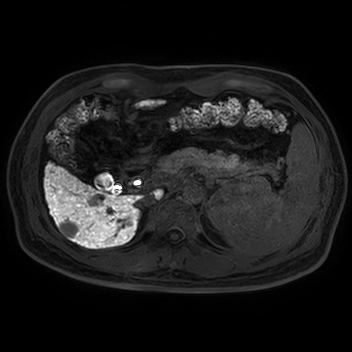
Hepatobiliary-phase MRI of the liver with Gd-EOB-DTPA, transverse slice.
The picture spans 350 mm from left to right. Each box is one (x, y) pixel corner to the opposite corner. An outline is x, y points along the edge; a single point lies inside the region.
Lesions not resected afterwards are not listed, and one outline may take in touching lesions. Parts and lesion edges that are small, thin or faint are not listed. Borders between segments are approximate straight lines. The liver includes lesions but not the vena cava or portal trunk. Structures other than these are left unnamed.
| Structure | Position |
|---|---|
| liver | outline 48,164 62,168 94,191 116,197 143,196 137,198 131,205 140,213 137,219 137,228 133,235 123,244 112,247 90,247 65,238 59,231 45,196 44,178 45,168 and outline 146,100 151,100 152,101 162,101 162,102 161,103 157,103 156,104 153,104 152,105 140,105 140,103 142,101 145,101 |
| spleen | outline 298,124 305,125 315,151 317,189 311,212 294,238 267,253 253,253 236,247 216,227 212,211 219,205 247,201 263,193 280,195 287,188 287,153 293,127 |
This slice passes through no resected lesion.